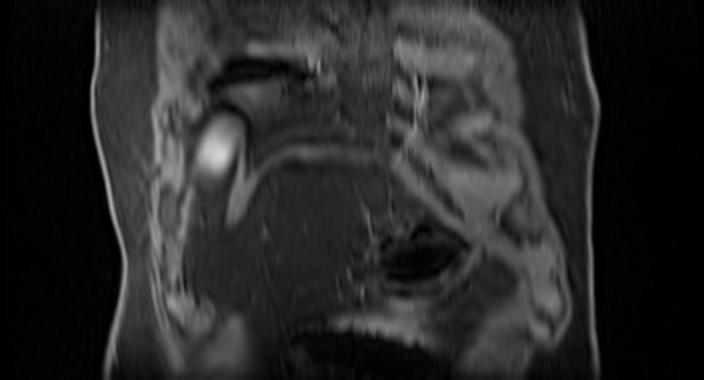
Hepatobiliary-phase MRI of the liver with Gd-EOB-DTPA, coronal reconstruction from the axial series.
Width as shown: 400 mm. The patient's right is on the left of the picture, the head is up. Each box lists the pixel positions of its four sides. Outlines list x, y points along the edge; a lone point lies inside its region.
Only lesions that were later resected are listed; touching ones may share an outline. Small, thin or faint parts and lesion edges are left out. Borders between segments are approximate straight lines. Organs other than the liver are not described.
S4: left=196, top=127, right=233, bottom=183.